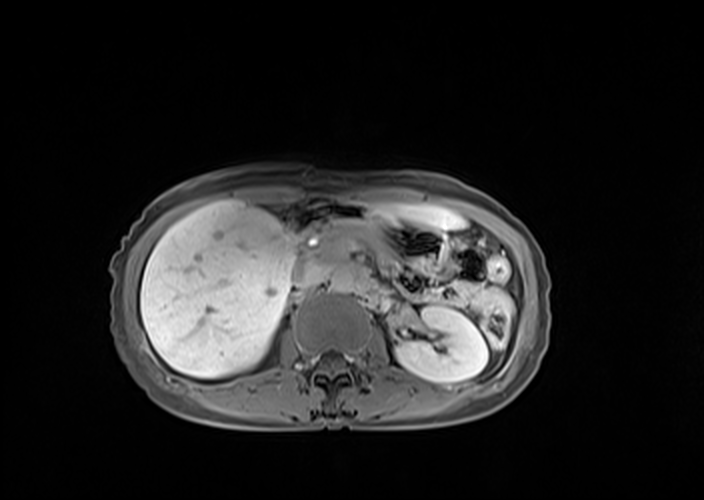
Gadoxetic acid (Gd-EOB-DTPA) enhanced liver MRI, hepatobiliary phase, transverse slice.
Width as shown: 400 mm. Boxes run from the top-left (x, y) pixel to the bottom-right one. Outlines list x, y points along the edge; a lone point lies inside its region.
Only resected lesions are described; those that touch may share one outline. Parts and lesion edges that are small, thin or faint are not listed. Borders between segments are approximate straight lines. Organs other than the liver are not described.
Segment III (left lateral section, inferior): (368, 204) to (469, 229). Segment V (right anterior section, inferior) occupies outline 228,200 261,210 279,224 293,254 285,307 148,263 150,254 172,226 200,208. Segment VI (right posterior section, inferior): outline 146,264 283,306 285,309 261,359 249,369 221,377 188,377 178,373 154,351 140,315 140,284.
No resected lesion lies on this slice.